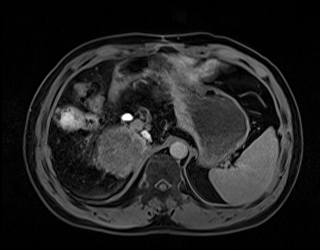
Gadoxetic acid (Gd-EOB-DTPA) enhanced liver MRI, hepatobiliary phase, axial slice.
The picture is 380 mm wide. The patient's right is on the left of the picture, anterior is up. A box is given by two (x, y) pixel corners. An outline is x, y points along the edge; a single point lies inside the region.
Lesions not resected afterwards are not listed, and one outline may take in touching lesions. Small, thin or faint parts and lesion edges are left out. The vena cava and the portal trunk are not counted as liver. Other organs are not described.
Liver: box (61, 109)-(83, 126) and point (185, 62) and point (208, 68). The spleen lies at (210, 129)-(276, 202). The hepatic lesion occupies (92, 125)-(151, 177), 73 mm across on this slice, darker than the surrounding parenchyma.